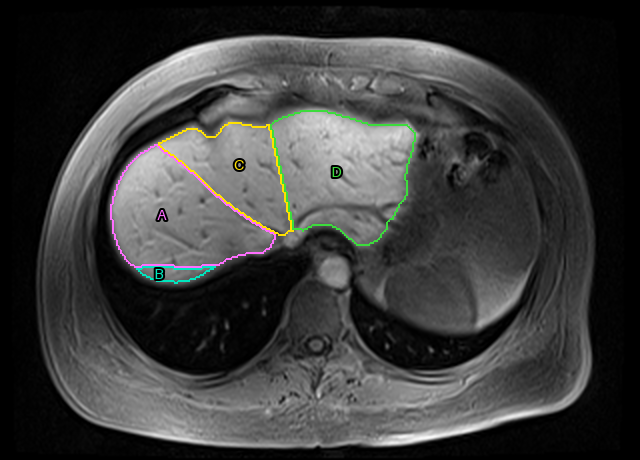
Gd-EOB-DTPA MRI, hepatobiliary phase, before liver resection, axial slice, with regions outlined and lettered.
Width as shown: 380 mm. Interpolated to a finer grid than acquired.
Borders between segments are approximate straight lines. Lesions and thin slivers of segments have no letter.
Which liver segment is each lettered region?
A: segment 8
B: segment 7
C: segment 4
D: segment 2